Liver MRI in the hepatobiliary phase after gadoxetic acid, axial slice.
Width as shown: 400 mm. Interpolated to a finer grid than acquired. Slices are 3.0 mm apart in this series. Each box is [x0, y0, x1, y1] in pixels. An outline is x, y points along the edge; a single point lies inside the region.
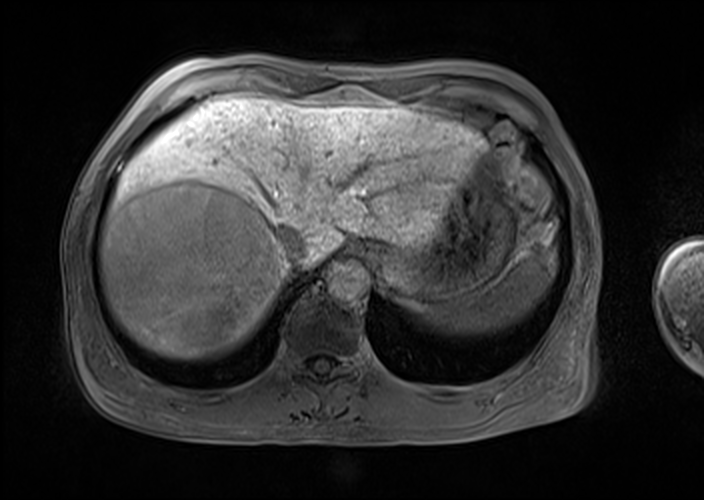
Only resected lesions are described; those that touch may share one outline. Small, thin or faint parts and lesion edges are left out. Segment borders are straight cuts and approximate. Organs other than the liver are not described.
S1: outline 324,220 341,230 347,236 347,241 323,263 306,269 302,265 308,251 304,230 314,222. S2 is seen at outline 394,108 403,108 434,124 471,124 489,140 485,161 469,181 455,186 455,193 443,206 431,237 423,245 398,245 379,237 350,235 322,219 346,117 342,110. S4 is seen at outline 240,98 289,104 290,108 298,110 345,112 323,206 323,221 314,221 303,233 284,225 210,105. S7 lies at outline 170,124 277,240 289,258 281,293 261,329 225,353 193,361 164,357 132,339 114,319 98,281 102,236 122,178 138,152. S8: outline 200,102 209,102 279,214 283,227 275,234 277,239 172,127 174,120. The liver lesion is seen at outline 168,182 209,184 261,208 275,232 281,256 277,299 257,331 225,353 203,359 176,359 120,325 104,301 98,281 102,236 116,208 122,202, in S7, 106 mm across on this slice, hypointense relative to the liver.